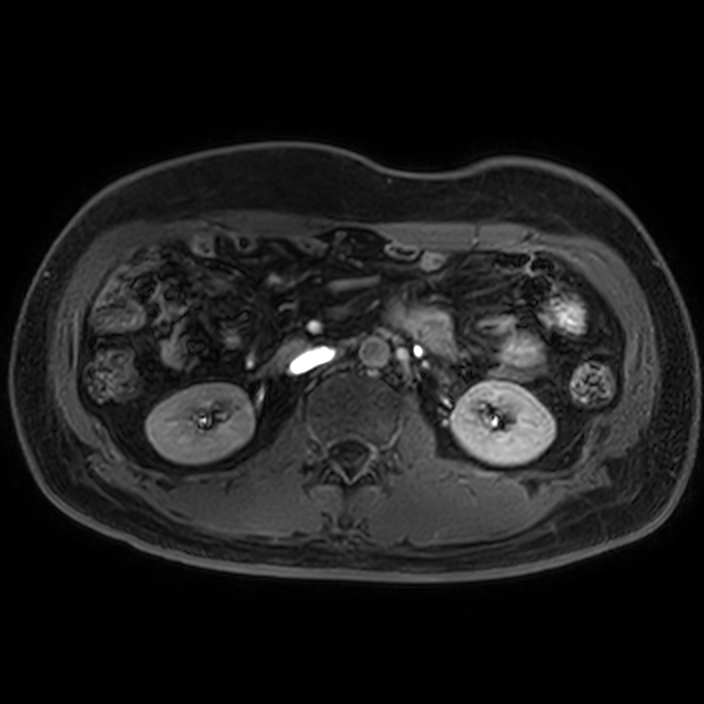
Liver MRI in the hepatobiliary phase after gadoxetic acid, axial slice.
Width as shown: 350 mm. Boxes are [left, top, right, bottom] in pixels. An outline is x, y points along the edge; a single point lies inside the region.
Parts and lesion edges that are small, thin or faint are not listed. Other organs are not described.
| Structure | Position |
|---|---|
| right back muscle group (paraspinal) | outline 292,464 302,478 313,474 303,482 304,492 318,482 341,488 343,503 333,523 326,521 311,533 294,531 278,537 196,521 168,503 172,490 188,484 245,486 285,474 |
| left back muscle group (paraspinal) | outline 422,464 482,480 511,476 529,492 529,513 521,523 503,533 467,543 380,539 368,525 368,514 356,515 352,511 354,500 366,486 377,486 391,494 392,480 401,480 |